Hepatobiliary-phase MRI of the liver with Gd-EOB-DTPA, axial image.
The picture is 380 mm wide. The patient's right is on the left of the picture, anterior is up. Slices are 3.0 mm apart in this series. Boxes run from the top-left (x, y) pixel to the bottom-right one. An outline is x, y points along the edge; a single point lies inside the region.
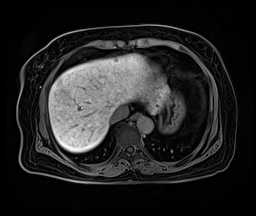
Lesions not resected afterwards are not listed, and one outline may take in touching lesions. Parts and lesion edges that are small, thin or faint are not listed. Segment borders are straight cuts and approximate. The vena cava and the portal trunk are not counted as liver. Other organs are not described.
{"liver": "(49, 54) to (169, 151)", "hepatic lesion": "(114, 57) to (118, 61); located in segment II; 8 mm across on this slice; darker than the surrounding parenchyma"}